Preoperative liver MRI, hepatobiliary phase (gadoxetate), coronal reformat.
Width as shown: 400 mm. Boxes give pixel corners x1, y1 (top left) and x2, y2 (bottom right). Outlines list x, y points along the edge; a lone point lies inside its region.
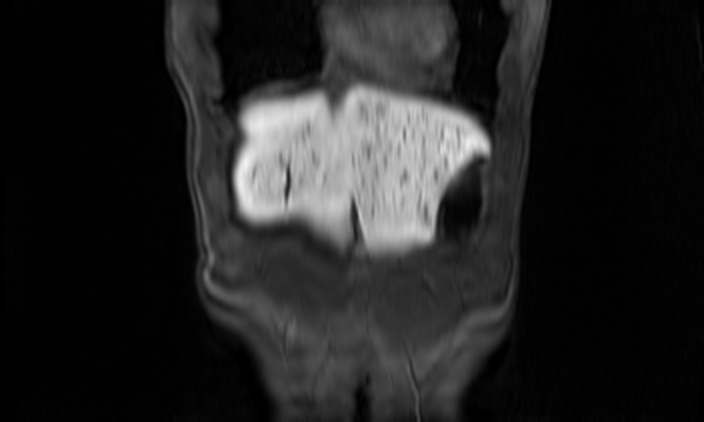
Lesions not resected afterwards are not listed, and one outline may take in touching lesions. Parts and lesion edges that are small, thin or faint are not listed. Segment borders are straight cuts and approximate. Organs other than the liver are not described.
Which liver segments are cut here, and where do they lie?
Segment II is seen at outline 355,90 408,90 411,95 436,100 439,106 455,106 465,116 477,117 475,125 489,138 487,151 475,157 472,163 466,163 462,173 358,173 350,130 350,101. Segment III occupies outline 358,174 459,174 459,177 453,188 445,191 437,207 437,230 432,242 425,242 422,247 405,247 397,257 370,257 356,214 356,191 360,188. Segment IV lies at outline 343,90 348,100 351,95 349,130 359,186 355,210 343,222 351,228 350,247 319,242 330,233 311,231 311,221 259,221 250,183 282,125 282,96 328,95 335,106 346,106. Segment V occupies outline 236,174 255,174 255,177 249,180 255,191 253,215 236,214 234,207 240,204 240,201 236,199 238,193 234,183. Segment VIII is seen at outline 249,95 276,100 283,114 273,133 271,151 261,159 257,172 235,173 230,164 236,154 230,149 240,141 240,133 230,125 230,117 236,114 234,101 246,100.